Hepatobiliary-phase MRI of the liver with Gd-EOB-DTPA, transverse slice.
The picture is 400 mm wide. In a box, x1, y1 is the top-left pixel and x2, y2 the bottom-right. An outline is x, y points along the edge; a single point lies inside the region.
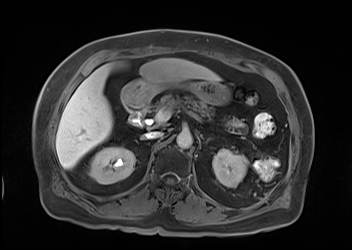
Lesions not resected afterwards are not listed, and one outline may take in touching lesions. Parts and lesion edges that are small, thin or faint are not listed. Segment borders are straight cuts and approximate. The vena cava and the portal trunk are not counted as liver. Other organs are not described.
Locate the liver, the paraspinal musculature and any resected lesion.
The liver lies at outline 113,62 102,88 102,94 109,103 112,115 112,128 109,135 86,152 74,164 72,168 64,168 60,163 56,149 56,136 62,114 79,86 99,68 and outline 160,58 179,58 191,61 195,64 210,69 222,80 186,78 175,81 155,81 145,78 140,74 140,67 142,65. Right paraspinal musculature: outline 144,188 148,189 147,197 154,200 157,199 154,194 157,189 163,191 155,210 140,215 113,216 98,209 99,206 114,201 120,207 122,200. The left paraspinal musculature occupies outline 174,191 182,194 178,199 180,202 184,202 186,198 192,194 204,202 207,207 220,211 226,215 214,222 191,222 177,219 172,214 173,206 176,203 171,199.